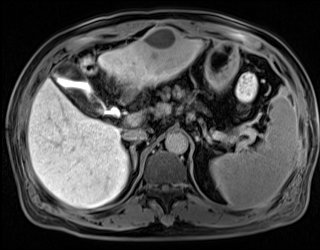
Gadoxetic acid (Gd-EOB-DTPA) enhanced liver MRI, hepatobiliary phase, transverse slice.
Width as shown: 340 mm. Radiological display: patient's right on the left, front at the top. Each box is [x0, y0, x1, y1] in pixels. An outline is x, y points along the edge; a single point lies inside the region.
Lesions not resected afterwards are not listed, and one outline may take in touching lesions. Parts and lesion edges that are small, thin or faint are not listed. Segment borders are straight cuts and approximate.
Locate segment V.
Outline 47,78 83,115 116,128 119,132 119,140 30,138 29,121 32,106.
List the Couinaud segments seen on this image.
Segments III, V and VI.
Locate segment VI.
Outline 29,138 119,141 128,155 128,182 117,196 106,203 93,207 72,205 55,195 36,173 30,153.
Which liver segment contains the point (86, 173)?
Segment VI.
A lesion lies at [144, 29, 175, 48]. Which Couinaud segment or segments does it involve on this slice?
Segment III.
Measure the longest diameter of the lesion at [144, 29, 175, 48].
About 34 mm.